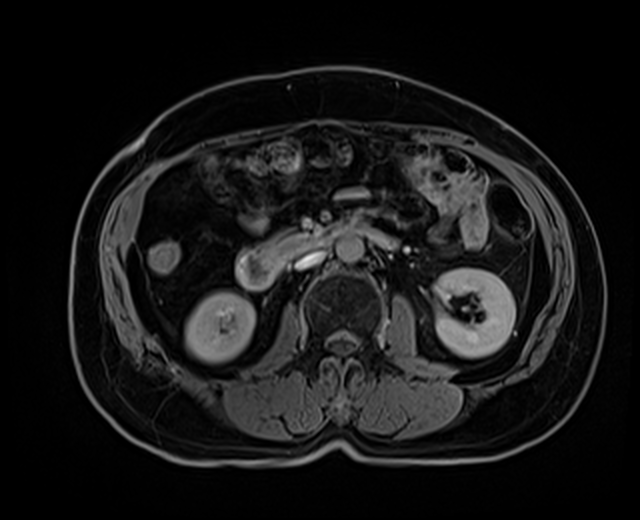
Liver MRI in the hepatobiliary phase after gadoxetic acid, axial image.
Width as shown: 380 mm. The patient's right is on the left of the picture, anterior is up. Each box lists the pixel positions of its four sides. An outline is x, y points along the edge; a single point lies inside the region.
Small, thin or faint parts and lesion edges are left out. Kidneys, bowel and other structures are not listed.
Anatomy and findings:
- Right paraspinal muscle group (erector spinae): outline (324, 374) (335, 376) (335, 391) (327, 407) (323, 408) (323, 419) (311, 431) (290, 433) (289, 441) (268, 441) (248, 435) (224, 413) (226, 392) (236, 384) (265, 384) (268, 380) (301, 376) (309, 386)
- Left paraspinal muscle group (erector spinae): outline (358, 372) (375, 374) (378, 382) (391, 376) (428, 386) (453, 386) (461, 392) (459, 413) (441, 429) (403, 439) (396, 439) (400, 433) (397, 429) (387, 435) (362, 431) (362, 410) (350, 395) (350, 380)